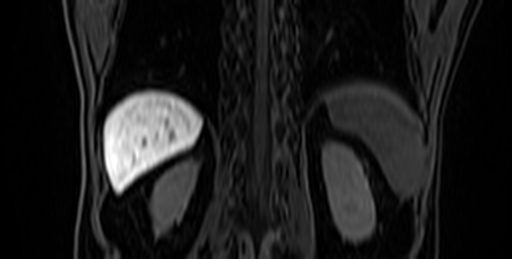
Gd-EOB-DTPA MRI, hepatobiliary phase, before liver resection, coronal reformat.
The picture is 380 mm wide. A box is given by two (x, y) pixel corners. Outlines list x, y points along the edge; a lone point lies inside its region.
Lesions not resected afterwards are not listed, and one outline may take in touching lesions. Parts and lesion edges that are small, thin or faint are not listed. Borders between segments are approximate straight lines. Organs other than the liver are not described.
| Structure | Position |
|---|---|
| segment 6 | outline (107, 121) (201, 121) (201, 124) (193, 144) (188, 149) (172, 153) (170, 157) (165, 157) (150, 169) (145, 169) (116, 193) (104, 156) (104, 126) |
| segment 7 | outline (135, 93) (170, 93) (173, 97) (180, 97) (186, 105) (195, 110) (201, 120) (108, 120) (112, 110) |
This slice passes through no resected lesion.